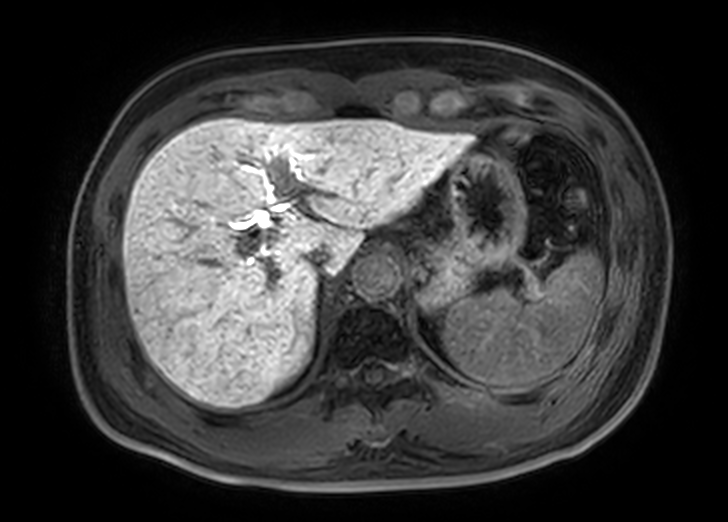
Gd-EOB-DTPA MRI, hepatobiliary phase, before liver resection, axial image.
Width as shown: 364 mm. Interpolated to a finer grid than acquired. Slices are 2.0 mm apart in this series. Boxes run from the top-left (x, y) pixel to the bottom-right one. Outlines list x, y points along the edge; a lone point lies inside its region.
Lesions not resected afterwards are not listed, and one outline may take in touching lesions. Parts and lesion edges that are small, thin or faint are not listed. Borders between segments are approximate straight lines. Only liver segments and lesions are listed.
{"segment I": "outline 302,220 325,220 353,228 363,232 363,239 347,263 332,273 328,269 330,254 325,249 304,251 300,247 296,226", "segment III": "outline 334,120 381,120 416,132 461,134 469,141 405,209 360,231 326,221 314,211 312,198 316,188 289,157 284,157 276,131 276,124 291,126", "segment IV": "outline 226,118 275,124 283,157 272,157 263,166 265,191 257,201 168,145 194,126", "segment V": "outline 166,146 255,202 238,207 225,220 233,253 241,263 126,273 124,224 132,192 144,168 and outline 290,228 295,230 297,234 297,243 303,250 303,253 299,257 276,259 274,250 288,235 288,230", "segment VI": "outline 288,258 301,258 313,272 311,339 299,369 265,397 237,407 214,405 190,395 154,363 130,311 126,274 257,264 268,276 275,276 278,260"}
No lesion that was later resected is cut by this slice.